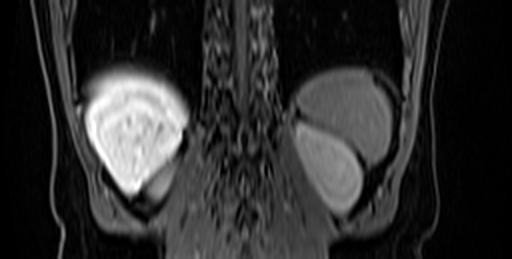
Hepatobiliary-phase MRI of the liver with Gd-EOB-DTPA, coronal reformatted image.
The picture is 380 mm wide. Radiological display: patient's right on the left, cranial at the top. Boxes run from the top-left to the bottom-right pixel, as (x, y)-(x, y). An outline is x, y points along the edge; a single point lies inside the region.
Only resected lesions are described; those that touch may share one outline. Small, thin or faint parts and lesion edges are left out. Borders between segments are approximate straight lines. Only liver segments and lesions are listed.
Couinaud segment VI lies at outline (91, 109) (182, 109) (185, 124) (175, 148) (139, 183) (133, 193) (126, 193) (112, 176) (94, 142) (90, 140) (88, 114). Couinaud segment VII is seen at outline (123, 73) (129, 77) (148, 77) (151, 81) (158, 81) (175, 94) (179, 108) (92, 108) (92, 102) (102, 82) (107, 77) (120, 77).
No lesion that was later resected is cut by this slice.